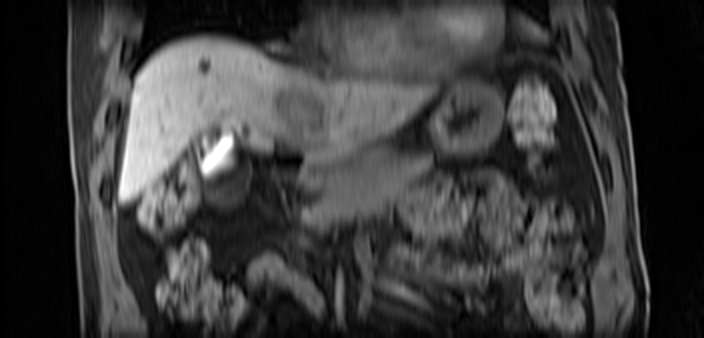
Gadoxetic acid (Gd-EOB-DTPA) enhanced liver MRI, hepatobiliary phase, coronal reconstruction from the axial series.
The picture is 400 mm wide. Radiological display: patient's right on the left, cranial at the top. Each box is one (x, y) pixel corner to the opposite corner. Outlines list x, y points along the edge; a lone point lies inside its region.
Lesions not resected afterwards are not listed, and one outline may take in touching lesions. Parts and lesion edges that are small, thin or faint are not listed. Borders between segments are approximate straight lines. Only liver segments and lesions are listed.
S2 lies at (304, 79) to (433, 137). S3 occupies (302, 137) to (371, 163). S4: outline 190,37 246,42 282,63 283,74 322,79 327,93 307,107 305,141 251,152 236,136 195,136 177,147 164,122 184,107 166,89 143,89 136,80 157,53. S5 lies at (118, 142) to (179, 205). S8: outline 135,84 141,85 143,90 166,90 183,107 180,115 171,115 163,122 165,130 171,133 172,142 124,142 132,85. The hepatic lesion lies at (274, 85) to (325, 136), located in S4, partly also S2, longest diameter 33 mm here, hypointense to the surrounding liver.